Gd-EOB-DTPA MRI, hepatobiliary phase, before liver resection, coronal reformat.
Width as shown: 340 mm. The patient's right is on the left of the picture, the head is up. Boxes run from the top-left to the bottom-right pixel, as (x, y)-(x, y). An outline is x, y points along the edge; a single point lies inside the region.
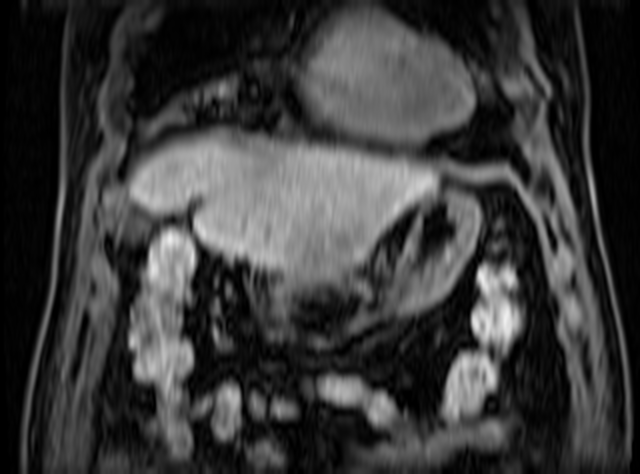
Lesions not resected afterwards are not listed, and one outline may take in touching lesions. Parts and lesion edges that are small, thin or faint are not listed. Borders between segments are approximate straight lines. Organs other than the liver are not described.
Segment 2 is seen at outline (256, 145) (352, 145) (355, 151) (380, 151) (383, 158) (406, 158) (409, 165) (428, 165) (429, 170) (240, 170). Segment 3 lies at outline (235, 171) (438, 171) (439, 189) (419, 196) (412, 210) (380, 230) (375, 255) (357, 264) (358, 275) (301, 282) (288, 269) (215, 256) (194, 235) (192, 212). Segment 4 occupies outline (193, 138) (224, 138) (227, 145) (255, 145) (255, 149) (218, 190) (208, 196) (191, 196) (180, 216) (155, 216) (144, 203) (133, 203) (128, 192) (138, 166) (155, 151) (164, 151) (167, 145) (190, 145).